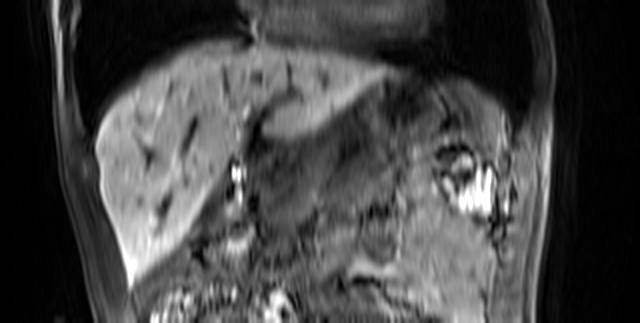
Hepatobiliary-phase MRI of the liver with Gd-EOB-DTPA, coronal reconstruction from the axial series.
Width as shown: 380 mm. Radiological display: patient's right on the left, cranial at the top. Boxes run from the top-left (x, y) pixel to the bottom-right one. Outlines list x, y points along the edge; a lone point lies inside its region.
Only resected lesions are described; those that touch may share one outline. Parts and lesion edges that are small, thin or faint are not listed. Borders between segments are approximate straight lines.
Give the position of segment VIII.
Outline 189,45 200,45 201,54 193,125 185,150 179,152 183,162 187,156 187,165 100,166 96,142 106,112 123,91 136,84 144,71 152,71 154,66 166,66.
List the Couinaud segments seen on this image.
Segments II, III, IV, V and VIII.
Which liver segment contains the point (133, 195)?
Segment V.
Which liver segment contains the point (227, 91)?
Segment IV.
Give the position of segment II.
Outline 263,45 342,50 345,56 357,56 359,61 387,66 391,74 361,90 342,110 333,110 330,115 272,115 268,105 258,104.